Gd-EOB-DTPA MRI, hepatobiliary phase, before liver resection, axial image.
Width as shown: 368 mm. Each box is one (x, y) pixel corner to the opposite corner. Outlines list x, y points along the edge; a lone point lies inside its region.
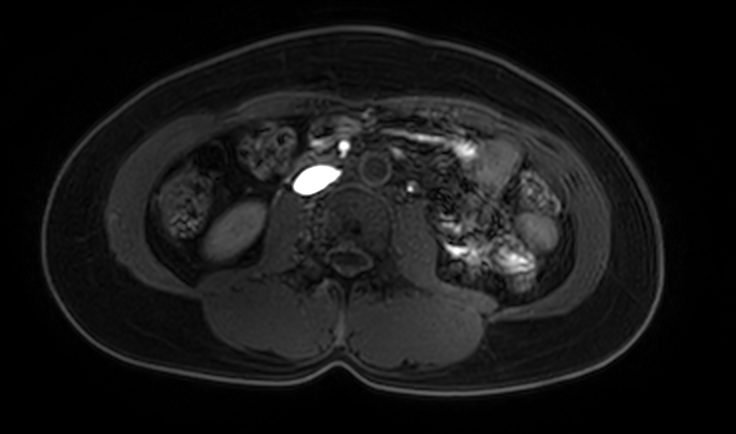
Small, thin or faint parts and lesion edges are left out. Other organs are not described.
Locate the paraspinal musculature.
The right paraspinal musculature occupies (204, 276) to (337, 359). The left paraspinal musculature occupies (350, 288) to (481, 367).